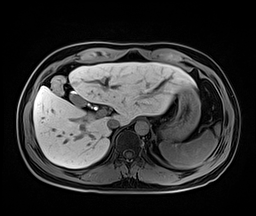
Hepatobiliary-phase MRI of the liver with Gd-EOB-DTPA, transverse slice.
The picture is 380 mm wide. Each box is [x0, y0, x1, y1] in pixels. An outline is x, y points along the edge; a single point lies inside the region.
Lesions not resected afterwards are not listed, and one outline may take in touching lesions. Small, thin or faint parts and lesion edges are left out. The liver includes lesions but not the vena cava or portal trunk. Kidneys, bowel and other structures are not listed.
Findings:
- Liver: outline 147,61 177,67 196,87 175,93 161,114 138,114 126,125 109,119 106,126 111,132 106,137 105,152 86,167 64,167 45,156 33,125 34,99 42,85 86,112 68,120 78,123 81,131 96,118 121,113 113,106 76,94 69,81 72,69 90,64
- Spleen: outline 205,130 211,131 215,138 218,140 218,142 204,160 199,164 187,167 174,166 169,163 161,154 159,150 159,145 161,142 168,142 171,145 180,147 182,144 198,139 204,133 and outline 218,122 220,123 220,135 219,136 216,134 216,132 214,129 214,126
- Hepatic lesion: outline 74,80 75,80 76,81 77,81 77,82 78,83 78,84 77,85 77,86 76,86 75,87 74,87 73,86 72,86 72,85 71,84 71,83 72,82 72,81 73,81; longest diameter 12 mm here